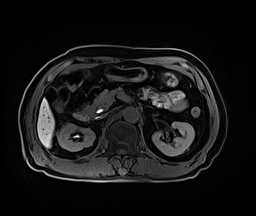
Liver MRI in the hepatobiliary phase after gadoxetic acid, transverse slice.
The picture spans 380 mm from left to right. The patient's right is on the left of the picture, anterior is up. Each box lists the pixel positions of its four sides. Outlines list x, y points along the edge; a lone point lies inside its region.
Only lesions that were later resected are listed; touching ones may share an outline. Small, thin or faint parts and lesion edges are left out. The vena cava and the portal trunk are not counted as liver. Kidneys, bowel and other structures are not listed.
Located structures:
- Liver: outline (43, 99) (46, 100) (53, 118) (53, 129) (50, 138) (50, 145) (48, 147) (45, 146) (41, 141) (37, 129) (39, 111)
- Right paraspinal musculature: outline (99, 157) (106, 157) (108, 163) (110, 163) (113, 160) (118, 160) (119, 166) (118, 168) (115, 169) (114, 174) (72, 175) (61, 173) (50, 166) (50, 163) (54, 160) (60, 162) (86, 164) (92, 158)
- Left paraspinal musculature: outline (140, 156) (148, 157) (159, 165) (179, 166) (179, 169) (175, 173) (167, 175) (137, 175) (132, 173) (126, 167) (123, 166) (126, 159) (131, 159) (134, 163)